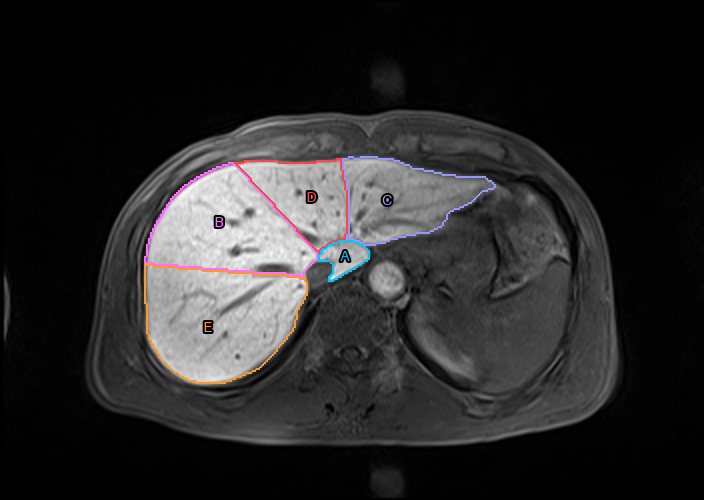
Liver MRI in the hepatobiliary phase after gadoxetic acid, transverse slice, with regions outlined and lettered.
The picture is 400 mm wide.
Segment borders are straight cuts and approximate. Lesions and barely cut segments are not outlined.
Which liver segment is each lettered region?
A: S1
B: S8
C: S2
D: S4
E: S7